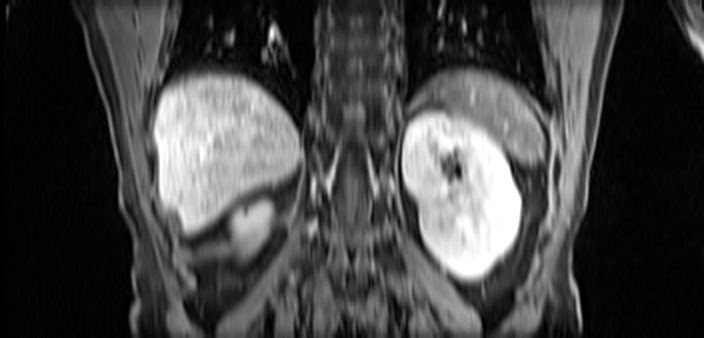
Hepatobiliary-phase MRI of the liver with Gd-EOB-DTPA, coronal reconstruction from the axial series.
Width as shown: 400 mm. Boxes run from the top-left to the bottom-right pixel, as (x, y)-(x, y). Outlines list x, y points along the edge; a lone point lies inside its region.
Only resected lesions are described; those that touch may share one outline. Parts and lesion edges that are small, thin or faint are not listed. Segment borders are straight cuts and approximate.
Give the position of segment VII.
(156, 74)-(297, 147).
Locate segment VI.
(158, 147)-(299, 231).
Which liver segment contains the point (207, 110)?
Segment VII.
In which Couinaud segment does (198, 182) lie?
Segment VI.
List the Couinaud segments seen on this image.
Segments VI and VII.